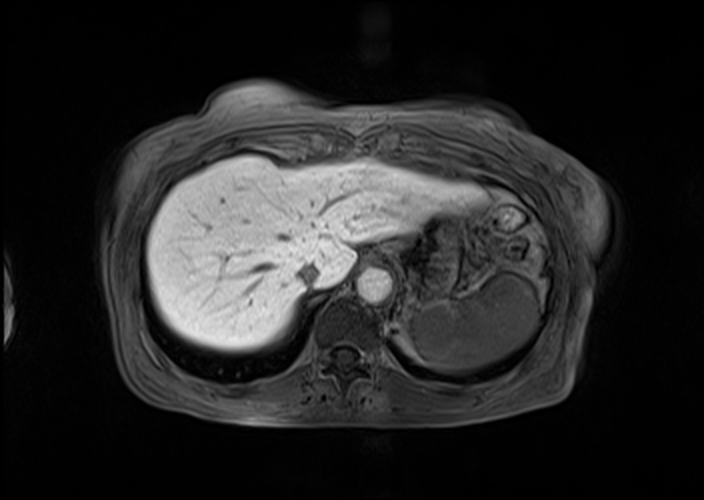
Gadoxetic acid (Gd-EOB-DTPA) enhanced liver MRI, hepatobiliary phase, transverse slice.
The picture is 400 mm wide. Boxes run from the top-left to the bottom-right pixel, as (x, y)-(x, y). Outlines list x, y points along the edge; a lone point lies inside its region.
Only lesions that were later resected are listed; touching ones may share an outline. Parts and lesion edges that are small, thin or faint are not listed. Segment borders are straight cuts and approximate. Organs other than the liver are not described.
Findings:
- Couinaud segment I: outline (320, 240) (341, 240) (347, 242) (357, 252) (355, 267) (343, 279) (340, 279) (335, 285) (327, 289) (314, 287) (314, 280) (318, 277) (318, 268) (308, 261) (310, 252) (314, 249) (314, 244)
- Couinaud segment II: outline (352, 162) (377, 162) (448, 180) (471, 182) (477, 186) (481, 197) (465, 209) (434, 215) (419, 229) (383, 239) (355, 245) (341, 239) (316, 241) (326, 166)
- Couinaud segment IV: outline (240, 156) (255, 156) (278, 168) (325, 166) (315, 243) (309, 257) (218, 165) (218, 162)
- Couinaud segment VII: outline (146, 266) (301, 270) (297, 277) (303, 284) (303, 291) (289, 317) (269, 339) (253, 345) (212, 345) (186, 335) (168, 319)
- Couinaud segment VIII: outline (212, 164) (217, 164) (307, 258) (309, 263) (303, 269) (146, 265) (148, 232) (162, 202) (182, 180)
No lesion that was later resected is cut by this slice.